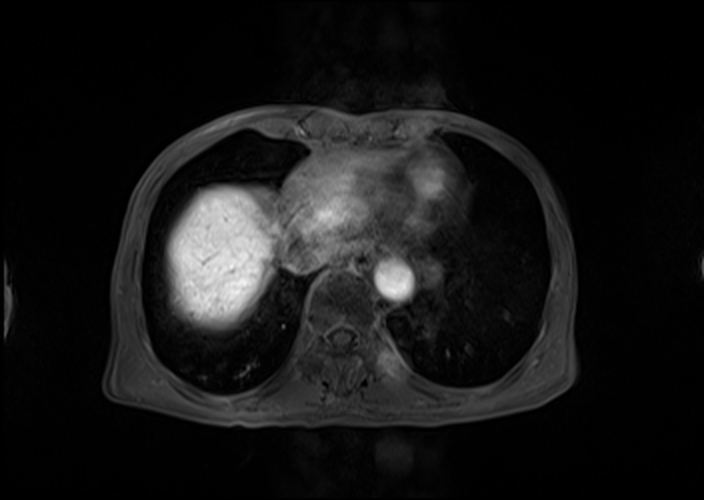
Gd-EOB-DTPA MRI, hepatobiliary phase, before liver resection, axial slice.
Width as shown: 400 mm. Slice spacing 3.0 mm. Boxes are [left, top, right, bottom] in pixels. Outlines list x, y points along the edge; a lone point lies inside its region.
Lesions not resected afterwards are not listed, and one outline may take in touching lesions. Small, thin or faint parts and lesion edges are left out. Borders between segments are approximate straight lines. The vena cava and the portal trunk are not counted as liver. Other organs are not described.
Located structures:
- Liver: [170, 186, 269, 323]